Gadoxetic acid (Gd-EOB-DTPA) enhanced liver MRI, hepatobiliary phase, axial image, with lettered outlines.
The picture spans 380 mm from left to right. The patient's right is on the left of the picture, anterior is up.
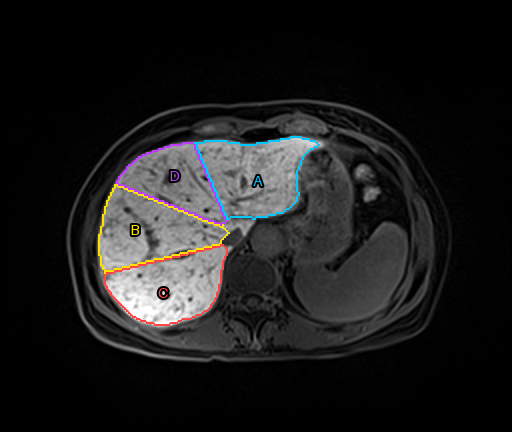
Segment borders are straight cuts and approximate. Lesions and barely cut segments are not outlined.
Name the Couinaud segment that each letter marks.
A: segment II
B: segment VIII
C: segment VII
D: segment IV